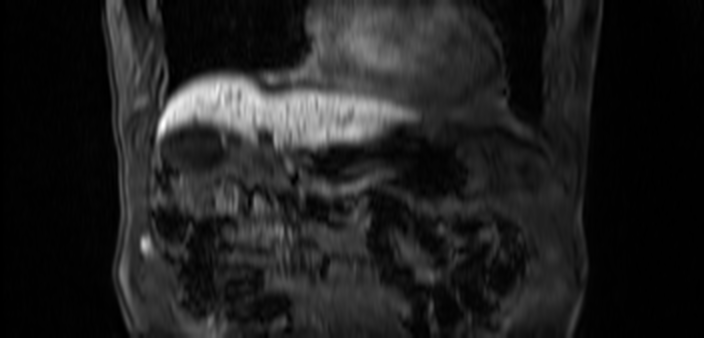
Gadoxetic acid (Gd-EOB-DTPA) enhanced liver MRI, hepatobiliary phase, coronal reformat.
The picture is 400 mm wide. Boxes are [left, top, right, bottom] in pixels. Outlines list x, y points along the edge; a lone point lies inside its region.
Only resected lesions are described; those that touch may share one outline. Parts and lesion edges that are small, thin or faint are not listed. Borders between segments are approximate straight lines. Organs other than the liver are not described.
S2 is seen at outline 296,90 334,90 337,95 374,95 377,100 400,100 403,106 410,106 417,112 419,125 285,126 288,112 296,104. S3 lies at outline 283,126 383,127 383,130 374,136 365,136 362,142 320,142 318,147 285,147 283,142 274,141 274,132. S4 is seen at outline 193,79 246,79 249,85 261,85 267,95 284,95 287,90 295,90 295,104 278,131 261,131 256,142 243,142 226,126 183,126 178,120 180,101 176,95. S8 lies at outline 175,95 175,98 179,101 179,114 177,117 177,120 181,122 181,125 180,126 167,126 165,128 163,135 159,136 158,135 158,128 160,125 160,117 168,109 168,101 172,100.
No resected lesion lies on this slice.